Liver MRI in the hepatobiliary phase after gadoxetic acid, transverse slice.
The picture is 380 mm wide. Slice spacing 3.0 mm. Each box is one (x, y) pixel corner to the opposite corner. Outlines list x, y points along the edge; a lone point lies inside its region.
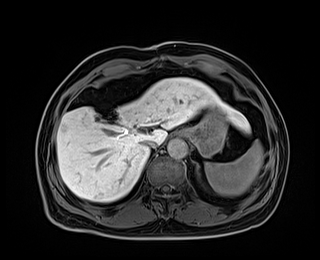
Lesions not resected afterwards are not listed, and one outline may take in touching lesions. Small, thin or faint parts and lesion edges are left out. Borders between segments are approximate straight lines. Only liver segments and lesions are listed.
Segment I (caudate lobe) is seen at (142, 128) to (167, 144). Segment II (left lateral section, superior) lies at outline 168,78 189,78 201,82 213,91 222,104 240,113 246,119 249,131 237,126 229,118 227,112 217,104 201,108 188,119 169,129 162,128 159,124 151,88 161,80. Segment IV (left medial section): outline 149,89 151,90 158,124 133,127 121,121 118,109 139,99. Segment VII (right posterior section, superior) occupies outline 141,141 142,141 141,143 144,146 148,148 148,156 131,188 125,194 113,200 98,201 82,197 75,193 66,184 61,175 58,158. Segment VIII (right anterior section, superior) is seen at outline 81,107 91,108 96,115 95,118 97,121 108,124 117,124 120,121 132,127 142,134 141,137 143,140 58,157 57,134 62,118 66,113.